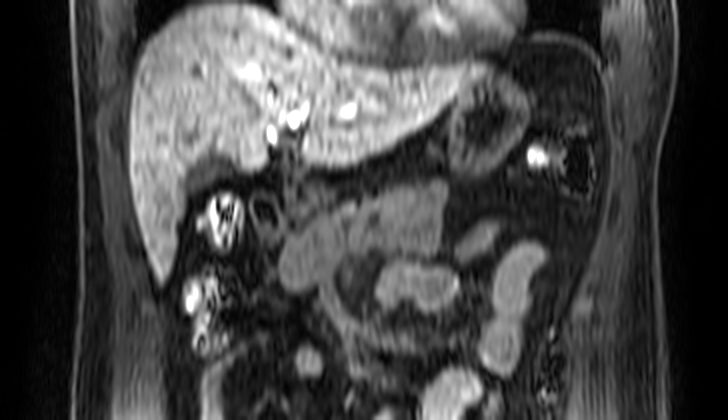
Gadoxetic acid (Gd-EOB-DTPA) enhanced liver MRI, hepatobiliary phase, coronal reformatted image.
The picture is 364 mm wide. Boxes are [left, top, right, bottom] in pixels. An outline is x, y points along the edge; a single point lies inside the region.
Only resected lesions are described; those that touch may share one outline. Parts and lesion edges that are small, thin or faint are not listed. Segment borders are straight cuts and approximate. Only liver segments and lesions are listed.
S2 is seen at (340, 95). S3 lies at (324, 145). S4 lies at (281, 63). S5 is seen at (160, 154). S8: (196, 70).
This slice passes through no resected lesion.